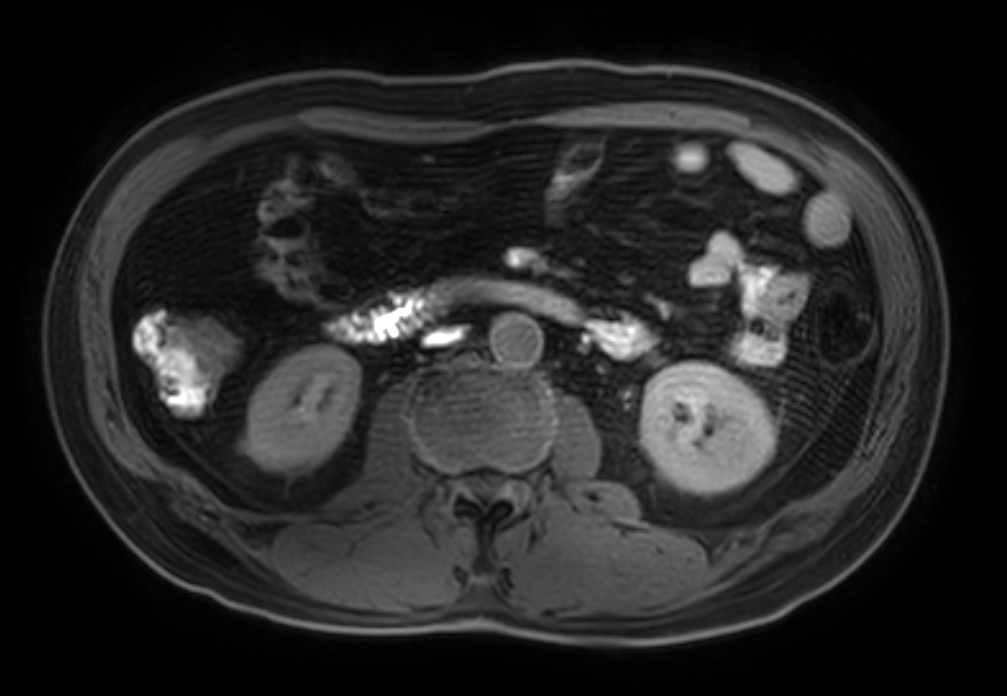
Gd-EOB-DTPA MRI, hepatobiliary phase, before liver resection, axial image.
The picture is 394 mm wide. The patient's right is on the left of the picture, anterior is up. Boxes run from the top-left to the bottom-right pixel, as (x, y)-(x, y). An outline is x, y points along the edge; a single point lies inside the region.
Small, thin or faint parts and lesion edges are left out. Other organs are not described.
The right paraspinal muscle group occupies outline (418, 512) (460, 521) (473, 532) (471, 561) (457, 573) (461, 589) (449, 602) (402, 609) (332, 602) (292, 588) (274, 565) (276, 537) (288, 528) (355, 525) (382, 515). The left paraspinal muscle group occupies outline (552, 495) (562, 495) (577, 511) (603, 519) (617, 530) (659, 533) (699, 545) (708, 557) (705, 573) (677, 595) (630, 608) (540, 610) (519, 604) (514, 598) (515, 574) (502, 558) (497, 535) (524, 525).